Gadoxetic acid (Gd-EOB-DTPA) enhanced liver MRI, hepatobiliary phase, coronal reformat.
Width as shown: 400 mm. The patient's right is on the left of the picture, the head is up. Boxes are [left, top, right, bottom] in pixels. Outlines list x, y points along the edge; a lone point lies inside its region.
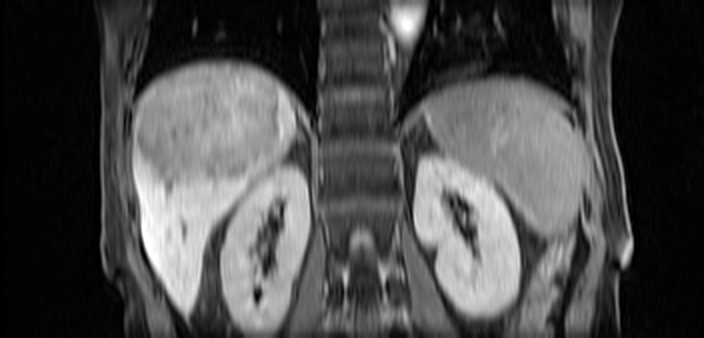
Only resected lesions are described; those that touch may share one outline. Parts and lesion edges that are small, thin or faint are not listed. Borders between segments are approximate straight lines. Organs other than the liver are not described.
{"segment 6": "outline 136,153 279,154 266,168 251,175 241,194 235,196 229,209 209,228 197,294 190,311 181,311 172,299 144,246 140,196 134,178", "segment 7": "outline 187,63 252,63 255,69 270,74 279,85 287,85 285,93 289,96 295,125 283,151 136,152 134,133 140,96 146,93 153,79 160,79 171,69 184,69", "focal liver lesion": "outline 187,63 250,63 275,85 287,85 285,109 277,117 275,151 255,157 238,179 173,184 171,179 157,179 156,170 138,151 134,133 140,96 153,79 162,79 171,69 184,69; in segment 7, partly also segment 6; 92 mm across on this slice"}